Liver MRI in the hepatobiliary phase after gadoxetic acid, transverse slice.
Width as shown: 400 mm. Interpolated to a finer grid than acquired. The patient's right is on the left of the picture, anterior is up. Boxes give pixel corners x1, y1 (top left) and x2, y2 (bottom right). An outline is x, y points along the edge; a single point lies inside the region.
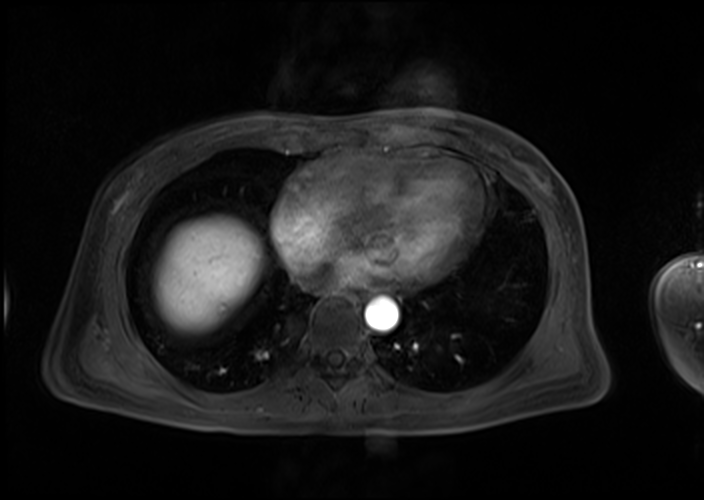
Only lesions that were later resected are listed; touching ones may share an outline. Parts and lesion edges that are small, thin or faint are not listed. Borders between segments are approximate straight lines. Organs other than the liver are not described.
On this slice:
- S4: outline 206,218 221,218 241,226 251,234 253,243
- S7: outline 246,292 249,295 245,301 217,329 203,335 180,335 170,331 156,309
- S8: outline 194,220 209,220 255,244 257,271 253,287 245,293 156,307 152,299 154,274 164,246 182,224
This slice passes through no resected lesion.